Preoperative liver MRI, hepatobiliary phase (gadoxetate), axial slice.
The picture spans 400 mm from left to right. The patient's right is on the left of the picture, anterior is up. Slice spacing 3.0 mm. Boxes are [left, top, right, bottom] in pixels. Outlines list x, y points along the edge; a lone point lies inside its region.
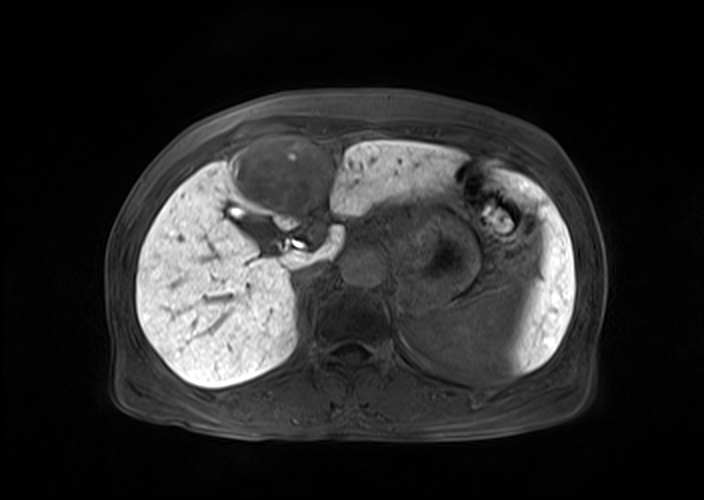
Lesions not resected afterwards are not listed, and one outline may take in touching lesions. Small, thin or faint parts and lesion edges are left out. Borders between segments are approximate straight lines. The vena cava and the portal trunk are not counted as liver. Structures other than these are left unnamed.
{"liver": "outline 262,136 315,140 336,178 348,148 372,140 469,157 437,189 359,215 328,201 291,229 228,197 223,217 262,258 313,254 336,224 345,235 331,259 287,270 289,355 237,383 198,385 142,329 140,252 188,178 and outline 498,168 525,176 545,192 569,232 573,250 575,297 571,319 553,353 527,373 514,373 512,354 534,280 544,279 540,273 540,260 546,234 538,202 518,201 502,183", "spleen": "[408, 290, 523, 371]", "liver lesion": "[230, 136, 335, 215]; located in S4; measuring 61 mm on this slice; darker than the surrounding parenchyma"}